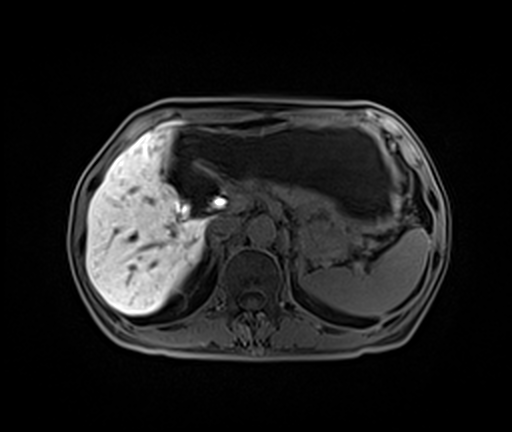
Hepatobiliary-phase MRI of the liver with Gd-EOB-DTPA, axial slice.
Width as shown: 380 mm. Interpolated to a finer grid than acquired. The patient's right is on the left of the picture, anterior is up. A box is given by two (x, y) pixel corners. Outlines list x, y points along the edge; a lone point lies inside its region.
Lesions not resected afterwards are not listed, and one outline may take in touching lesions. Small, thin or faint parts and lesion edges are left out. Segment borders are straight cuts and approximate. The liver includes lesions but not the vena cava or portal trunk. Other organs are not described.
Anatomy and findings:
- Liver: outline (170, 120) (179, 123) (167, 130) (155, 148) (157, 185) (169, 209) (176, 216) (184, 220) (197, 220) (211, 214) (213, 219) (206, 221) (205, 227) (201, 230) (203, 253) (199, 263) (175, 286) (171, 299) (149, 313) (124, 315) (98, 293) (86, 273) (90, 198) (110, 169) (116, 154) (123, 152) (146, 132)
- Spleen: outline (410, 230) (425, 232) (427, 257) (415, 287) (391, 309) (379, 315) (352, 315) (320, 301) (304, 287) (304, 276) (313, 274) (314, 270) (320, 268) (345, 268) (352, 276) (367, 276)